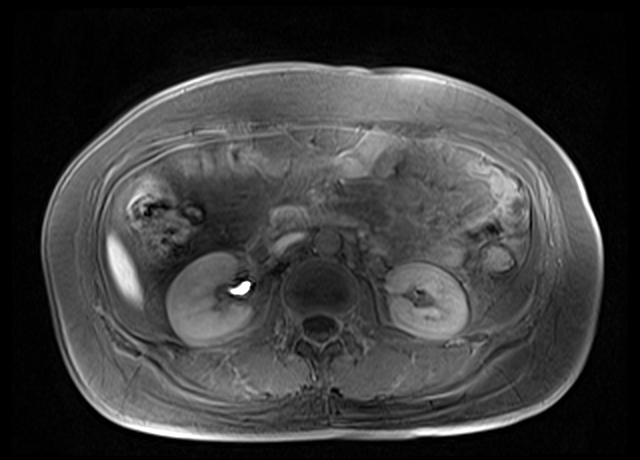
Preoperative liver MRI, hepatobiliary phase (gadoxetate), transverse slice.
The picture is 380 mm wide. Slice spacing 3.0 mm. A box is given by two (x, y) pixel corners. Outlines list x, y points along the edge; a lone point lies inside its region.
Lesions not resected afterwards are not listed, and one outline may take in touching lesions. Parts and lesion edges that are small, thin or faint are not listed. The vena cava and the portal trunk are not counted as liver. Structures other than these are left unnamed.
The liver is seen at outline (110, 238) (113, 238) (121, 246) (133, 270) (133, 277) (137, 282) (137, 289) (139, 290) (139, 297) (137, 299) (132, 299) (129, 295) (126, 295) (116, 279) (116, 274) (112, 269) (110, 256) (108, 255) (108, 240). The right paraspinal musculature lies at outline (272, 340) (277, 340) (273, 347) (282, 356) (305, 360) (311, 368) (309, 385) (289, 397) (241, 393) (216, 397) (180, 381) (168, 365) (172, 356) (187, 356) (225, 366) (238, 350). The left paraspinal musculature occupies outline (372, 346) (391, 348) (412, 356) (452, 348) (471, 348) (471, 353) (459, 369) (439, 385) (409, 395) (348, 395) (334, 385) (330, 368) (336, 360) (355, 358) (356, 352) (363, 354).
No lesion that was later resected is cut by this slice.